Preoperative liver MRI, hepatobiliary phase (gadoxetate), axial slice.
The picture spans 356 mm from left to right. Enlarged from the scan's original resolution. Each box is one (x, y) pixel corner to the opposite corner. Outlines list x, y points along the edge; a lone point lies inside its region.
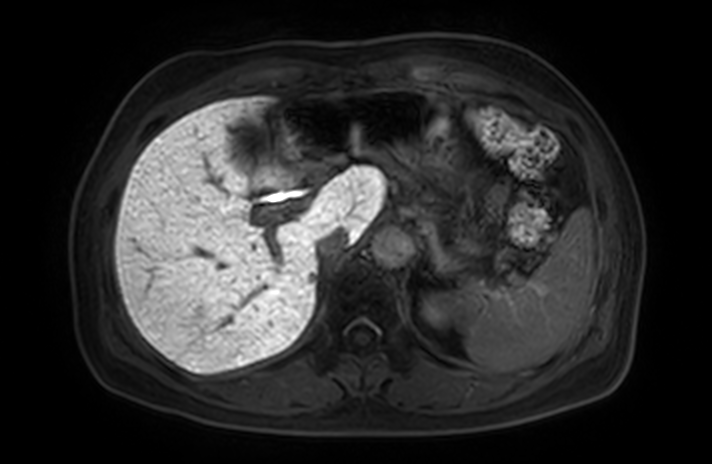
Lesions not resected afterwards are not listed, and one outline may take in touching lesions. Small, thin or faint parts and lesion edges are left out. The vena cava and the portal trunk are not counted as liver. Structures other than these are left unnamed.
Liver: outline 234,98 261,98 255,117 227,128 227,145 255,178 245,194 247,221 272,254 280,253 278,228 305,216 348,168 379,170 385,189 355,241 334,229 315,242 313,309 287,347 237,367 192,371 134,323 118,277 116,228 128,178 150,142 184,116. The spleen occupies outline 574,212 589,214 593,281 571,329 553,351 529,363 511,367 484,365 466,347 466,326 460,317 464,292 473,288 482,294 495,294 496,290 505,294 506,290 529,284 548,263. The focal liver lesion is seen at outline 196,306 201,306 203,308 203,317 192,317 192,310, measuring 7 mm on this slice, hypointense to the surrounding liver.